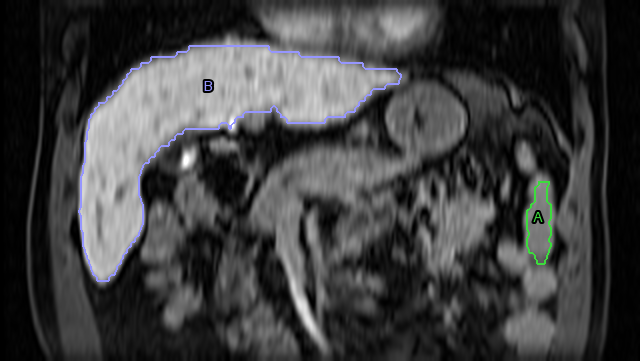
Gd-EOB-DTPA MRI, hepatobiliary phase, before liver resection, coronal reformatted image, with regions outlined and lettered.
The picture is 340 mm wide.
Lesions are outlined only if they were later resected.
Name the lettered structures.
A: spleen
B: liver